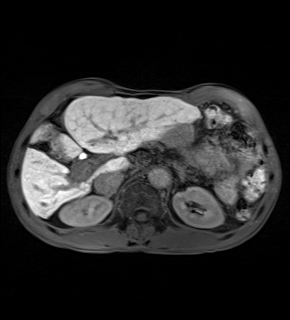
Preoperative liver MRI, hepatobiliary phase (gadoxetate), transverse slice.
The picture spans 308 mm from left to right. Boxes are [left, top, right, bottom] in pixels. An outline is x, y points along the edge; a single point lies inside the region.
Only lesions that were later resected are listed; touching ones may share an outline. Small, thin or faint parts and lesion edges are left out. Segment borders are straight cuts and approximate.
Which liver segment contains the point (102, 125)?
Segment 3.
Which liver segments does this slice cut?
Segments 1, 3, 4, 5 and 6.
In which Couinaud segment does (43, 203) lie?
Segment 6.